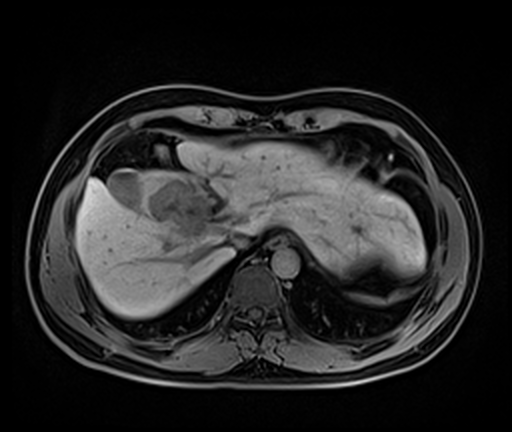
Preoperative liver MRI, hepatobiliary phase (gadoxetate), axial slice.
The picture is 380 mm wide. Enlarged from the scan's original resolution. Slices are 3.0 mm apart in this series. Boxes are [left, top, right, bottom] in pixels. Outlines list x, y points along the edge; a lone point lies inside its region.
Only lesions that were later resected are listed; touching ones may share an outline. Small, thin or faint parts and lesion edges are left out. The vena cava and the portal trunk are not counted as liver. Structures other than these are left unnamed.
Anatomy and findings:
- Liver: [74, 142, 425, 317]
- Spleen: outline 398,290 411,290 413,293 409,297 406,297 397,303 390,303 389,305 366,305 357,299 350,299 346,295 348,292 355,292 360,296 389,298
- Liver lesion: [148, 180, 209, 235]; longest diameter 48 mm here; hypointense to the surrounding liver